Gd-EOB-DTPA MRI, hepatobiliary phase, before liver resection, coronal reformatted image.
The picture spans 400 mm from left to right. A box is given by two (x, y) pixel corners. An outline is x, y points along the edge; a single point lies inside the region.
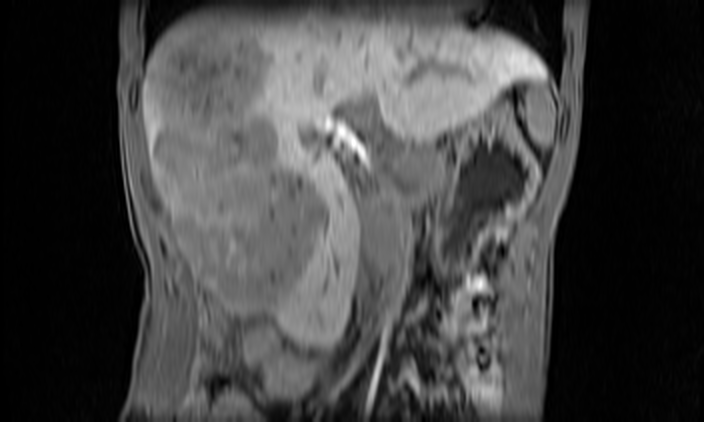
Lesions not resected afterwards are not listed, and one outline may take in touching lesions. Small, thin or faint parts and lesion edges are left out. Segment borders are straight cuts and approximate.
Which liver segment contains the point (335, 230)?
Couinaud segment IV.
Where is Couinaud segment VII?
Outline (237, 5) (248, 5) (251, 17) (245, 59) (247, 88) (239, 96) (247, 101) (245, 125) (145, 126) (144, 75) (150, 67) (148, 59) (160, 46) (162, 38) (189, 16) (234, 11).
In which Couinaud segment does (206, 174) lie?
Couinaud segment VI.
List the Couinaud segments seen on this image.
Couinaud segments II, III, IV, V, VI, VII and VIII.
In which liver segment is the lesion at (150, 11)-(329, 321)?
Couinaud segments V, VI and VII.
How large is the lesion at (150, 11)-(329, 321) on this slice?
About 178 mm.
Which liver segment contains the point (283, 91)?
Couinaud segment VIII.